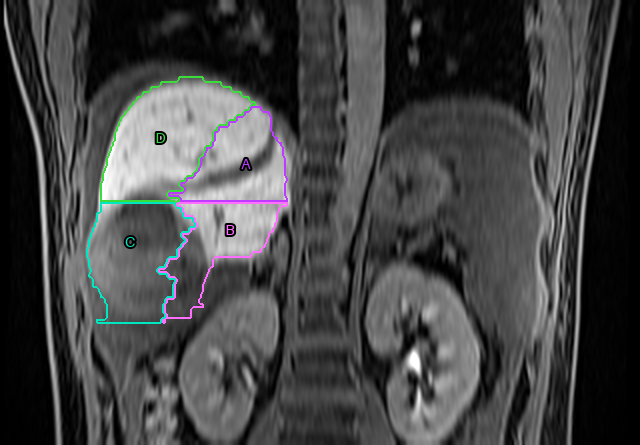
Gd-EOB-DTPA MRI, hepatobiliary phase, before liver resection, coronal reformatted image, with lettered outlines.
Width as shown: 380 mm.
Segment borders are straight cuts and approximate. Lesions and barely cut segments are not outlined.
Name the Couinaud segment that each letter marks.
A: Couinaud segment VII
B: Couinaud segment VI
C: Couinaud segment V
D: Couinaud segment VIII